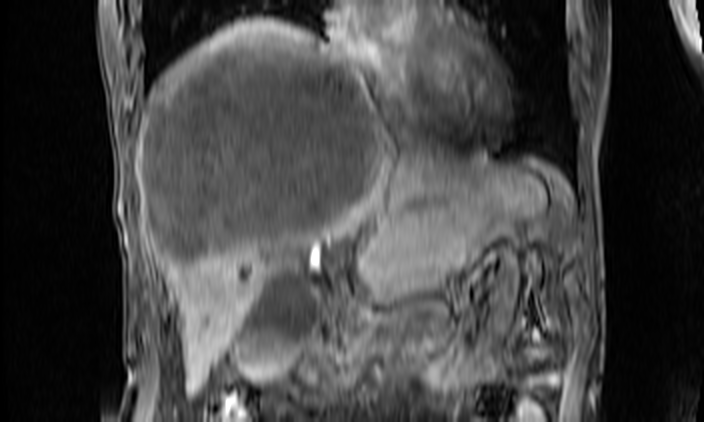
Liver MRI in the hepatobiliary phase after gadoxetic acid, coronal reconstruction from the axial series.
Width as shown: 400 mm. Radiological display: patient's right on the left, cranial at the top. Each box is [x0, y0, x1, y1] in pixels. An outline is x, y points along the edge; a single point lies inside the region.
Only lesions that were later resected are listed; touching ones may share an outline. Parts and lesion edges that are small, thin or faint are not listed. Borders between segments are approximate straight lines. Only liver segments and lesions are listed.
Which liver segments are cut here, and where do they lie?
Segment 2: outline 391,147 395,153 414,153 431,164 447,164 465,174 522,169 545,186 545,214 538,221 494,221 483,228 487,241 472,253 366,252 386,230. Segment 3 is seen at [356, 253, 471, 294]. Segment 4 lies at [320, 52, 391, 252]. Segment 5 occupies outline 167,274 265,274 261,294 251,302 235,336 225,344 221,362 209,370 205,383 190,400 184,388 182,317 176,291 168,283. Segment 8: [134, 16, 333, 274]. The lesion occupies [142, 26, 383, 268], located in segment 8, partly also segment 4, 155 mm across on this slice, hypointense to the surrounding liver.